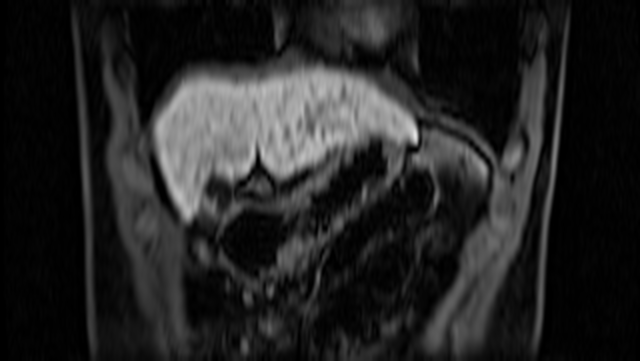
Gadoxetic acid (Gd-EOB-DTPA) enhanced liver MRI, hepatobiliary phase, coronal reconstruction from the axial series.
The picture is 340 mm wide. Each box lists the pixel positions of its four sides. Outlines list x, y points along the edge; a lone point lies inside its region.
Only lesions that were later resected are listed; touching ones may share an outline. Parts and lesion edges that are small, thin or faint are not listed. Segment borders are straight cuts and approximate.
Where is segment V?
Outline (163, 129) (165, 131) (165, 145) (167, 148) (167, 179) (160, 162) (160, 153) (156, 139) (156, 130).
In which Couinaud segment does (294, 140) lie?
Segment III.
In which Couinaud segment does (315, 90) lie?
Segment II.
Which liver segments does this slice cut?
Segments II, III, IV and V.